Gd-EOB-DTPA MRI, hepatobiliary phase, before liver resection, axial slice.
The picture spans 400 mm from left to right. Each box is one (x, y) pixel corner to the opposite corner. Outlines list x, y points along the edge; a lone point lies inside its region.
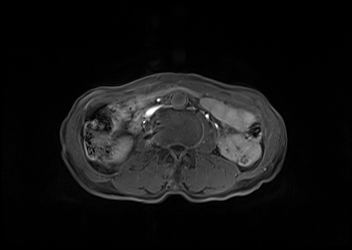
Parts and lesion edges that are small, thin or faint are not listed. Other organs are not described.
Findings:
- Right paraspinal musculature: (114, 161) to (168, 194)
- Left paraspinal musculature: (183, 160) to (235, 192)